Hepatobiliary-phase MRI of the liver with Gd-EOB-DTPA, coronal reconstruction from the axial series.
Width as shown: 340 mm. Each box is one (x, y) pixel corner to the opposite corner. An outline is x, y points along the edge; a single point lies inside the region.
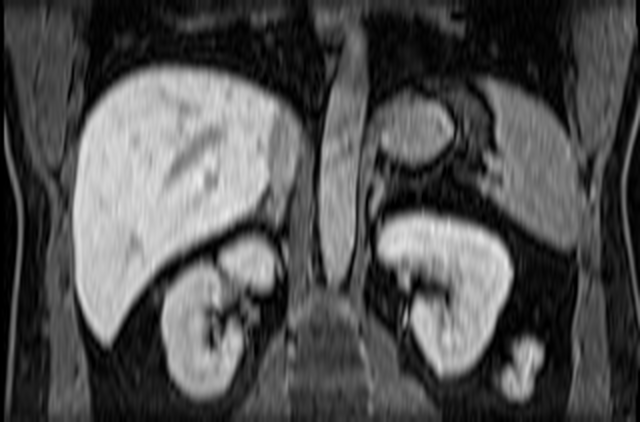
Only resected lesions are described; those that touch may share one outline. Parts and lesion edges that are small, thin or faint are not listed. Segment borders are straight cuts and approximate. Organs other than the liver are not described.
Couinaud segment VI is seen at outline 76,191 258,191 259,196 250,210 233,217 222,230 211,230 208,236 199,236 196,243 185,243 182,250 165,256 127,304 111,341 103,342 88,321 78,295 74,235. Couinaud segment VII occupies outline 151,66 194,66 197,73 226,73 271,100 273,117 262,190 76,190 82,140 92,113 113,86 120,86 133,73 148,73.